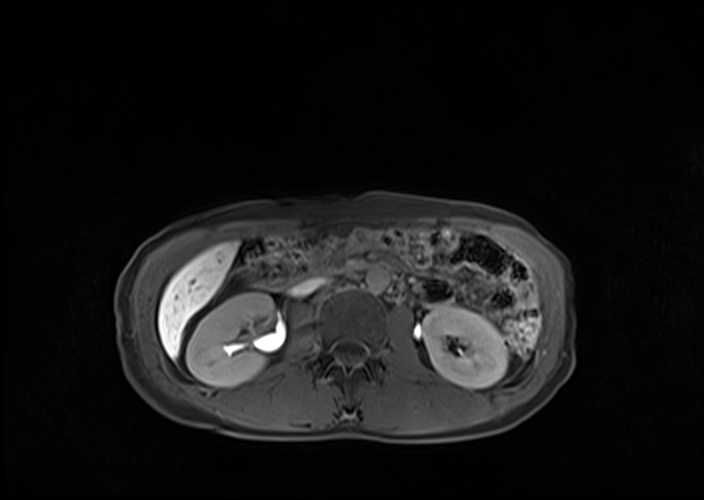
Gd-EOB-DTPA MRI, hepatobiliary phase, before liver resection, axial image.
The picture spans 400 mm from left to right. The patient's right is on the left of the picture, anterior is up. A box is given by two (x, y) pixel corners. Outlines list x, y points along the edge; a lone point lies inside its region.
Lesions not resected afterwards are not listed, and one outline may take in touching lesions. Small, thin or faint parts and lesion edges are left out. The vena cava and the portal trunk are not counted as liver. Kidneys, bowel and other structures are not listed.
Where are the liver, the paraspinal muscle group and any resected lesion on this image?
Liver: outline (222, 242) (239, 242) (237, 253) (233, 254) (213, 297) (185, 322) (179, 353) (177, 357) (170, 357) (158, 327) (160, 302) (166, 286) (186, 262). Right paraspinal muscle group: (214, 372)-(339, 425). The left paraspinal muscle group is seen at (352, 376)-(487, 431).
This slice passes through no resected lesion.